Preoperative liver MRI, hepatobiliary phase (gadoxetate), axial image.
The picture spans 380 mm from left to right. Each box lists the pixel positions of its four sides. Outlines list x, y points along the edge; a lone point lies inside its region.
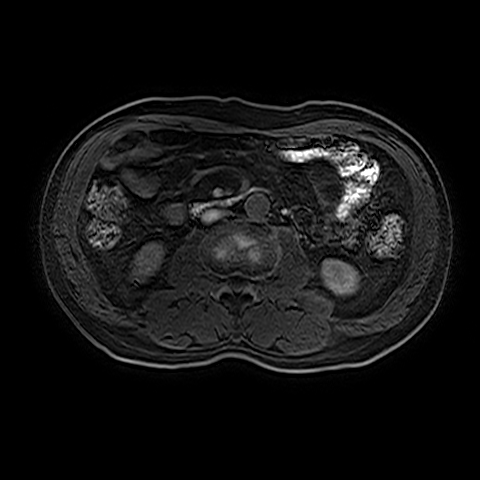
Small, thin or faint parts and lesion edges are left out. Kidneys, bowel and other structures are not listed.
Right paraspinal muscle group: outline (203, 299) (223, 305) (232, 316) (231, 331) (220, 337) (218, 341) (204, 342) (192, 339) (185, 347) (176, 347) (161, 342) (146, 331) (144, 318) (147, 314) (177, 307) (178, 301) (192, 303). The left paraspinal muscle group lies at outline (264, 300) (281, 309) (292, 309) (320, 316) (329, 327) (329, 338) (325, 345) (308, 353) (289, 353) (275, 346) (269, 349) (255, 344) (245, 330) (241, 317) (248, 309) (259, 306).